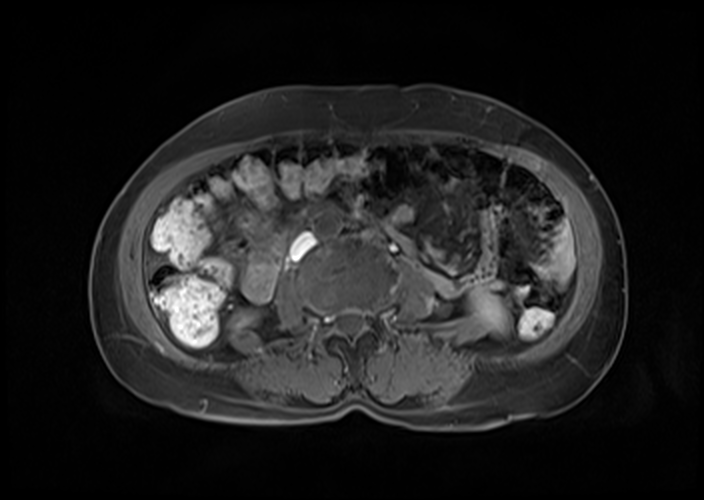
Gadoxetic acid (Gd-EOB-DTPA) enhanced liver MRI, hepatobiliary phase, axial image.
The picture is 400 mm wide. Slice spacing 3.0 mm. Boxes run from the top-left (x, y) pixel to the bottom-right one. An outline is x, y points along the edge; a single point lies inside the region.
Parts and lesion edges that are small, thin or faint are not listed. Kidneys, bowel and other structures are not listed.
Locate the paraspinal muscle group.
Right paraspinal muscle group: outline 294,342 309,348 318,360 332,342 343,348 349,369 333,399 312,399 299,387 293,388 293,397 274,397 240,383 244,364 256,356 283,354. Left paraspinal muscle group: outline 408,324 451,342 473,358 475,369 455,395 418,397 416,389 401,399 382,399 372,389 368,366 378,346.